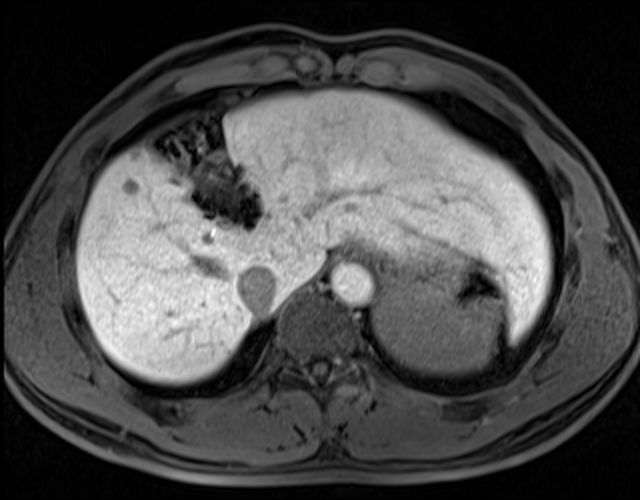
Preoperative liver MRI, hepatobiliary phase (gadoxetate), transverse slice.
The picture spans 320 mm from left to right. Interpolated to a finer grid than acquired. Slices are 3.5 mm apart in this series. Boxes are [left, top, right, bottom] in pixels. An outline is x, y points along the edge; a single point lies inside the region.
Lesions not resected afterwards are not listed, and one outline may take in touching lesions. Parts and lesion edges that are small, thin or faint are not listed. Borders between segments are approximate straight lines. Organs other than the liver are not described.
S1 lies at [258, 242, 325, 305]. S2 lies at outline 326,90 369,92 409,106 503,164 525,188 543,222 549,269 535,317 521,337 512,335 508,292 496,270 477,255 450,249 398,257 361,239 344,239 325,251 300,241 280,98. S4 lies at outline 272,98 281,100 285,116 299,241 272,241 262,247 252,233 262,215 260,196 246,181 244,168 234,163 228,153 224,118. S7 is seen at outline 82,226 237,278 237,293 251,319 231,353 213,371 187,381 152,379 114,359 94,333 80,295 78,238. S8: outline 132,150 143,150 161,162 171,177 185,186 189,201 208,220 249,230 261,246 257,265 248,267 239,277 232,277 82,225 98,180 112,162. Lesion 1: [122, 178, 139, 195], in S8, longest diameter 10 mm here, hypointense to the surrounding liver. Lesion 2 occupies [130, 150, 141, 163], 8 mm across on this slice, hypointense to the surrounding liver.